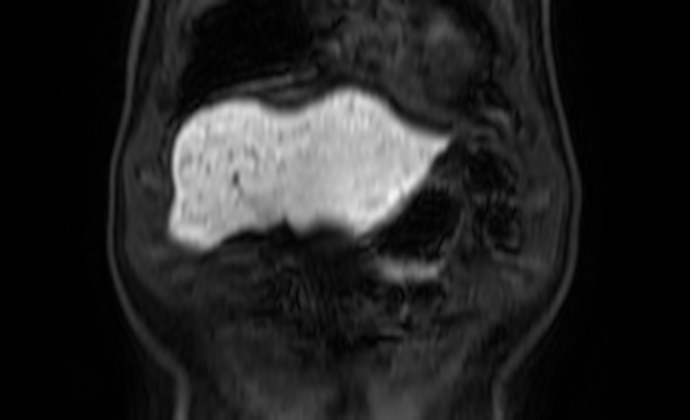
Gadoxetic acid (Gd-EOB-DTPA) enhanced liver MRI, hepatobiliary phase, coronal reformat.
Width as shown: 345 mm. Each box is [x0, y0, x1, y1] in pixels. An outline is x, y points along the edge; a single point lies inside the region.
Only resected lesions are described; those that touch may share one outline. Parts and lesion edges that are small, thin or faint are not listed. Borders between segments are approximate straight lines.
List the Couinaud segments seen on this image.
Segments II, III and IV.
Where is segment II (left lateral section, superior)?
Outline 335,92 362,92 384,104 407,128 439,139 300,139 318,104.
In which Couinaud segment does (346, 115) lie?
Segment II (left lateral section, superior).
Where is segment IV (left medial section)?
Outline 231,100 252,100 269,112 302,112 313,104 317,106 287,157 275,218 266,223 227,227 214,239 199,243 196,239 185,239 172,226 176,202 174,149 182,129 199,112.